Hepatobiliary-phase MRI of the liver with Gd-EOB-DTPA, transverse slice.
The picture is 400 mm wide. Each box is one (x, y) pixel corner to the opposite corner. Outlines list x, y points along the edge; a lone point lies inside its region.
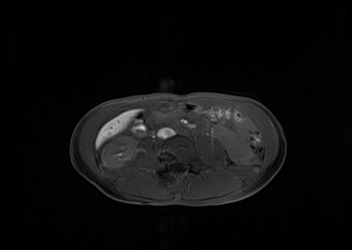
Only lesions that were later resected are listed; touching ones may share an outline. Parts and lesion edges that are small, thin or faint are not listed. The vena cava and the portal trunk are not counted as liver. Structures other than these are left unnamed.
The liver lies at outline 135,109 143,109 144,110 133,115 132,119 127,125 126,125 123,128 116,132 114,134 107,137 96,149 95,148 95,141 97,136 97,133 99,131 100,128 107,122 122,114 124,112 126,112 129,110 131,111. The right paraspinal musculature lies at (142, 185). The left paraspinal musculature lies at (219, 184).